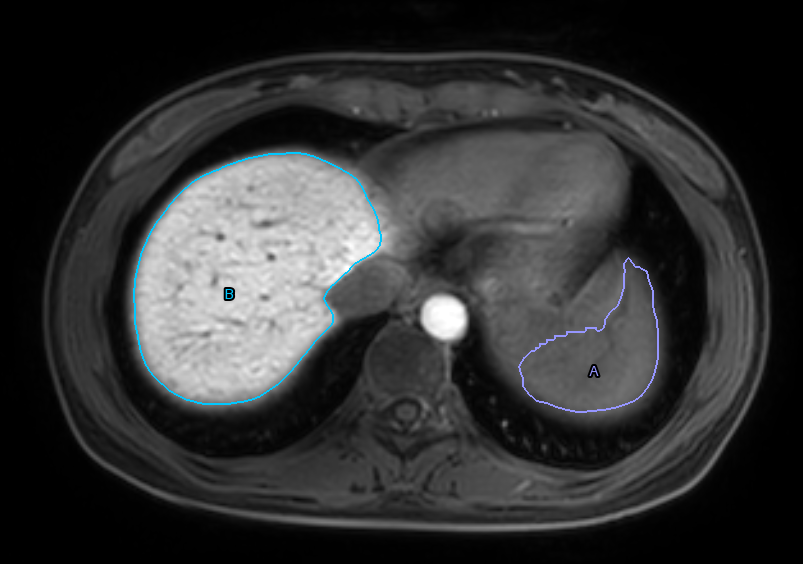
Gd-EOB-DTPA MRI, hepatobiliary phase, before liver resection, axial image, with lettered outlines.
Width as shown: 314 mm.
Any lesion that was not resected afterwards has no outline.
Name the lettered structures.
A: spleen
B: liver